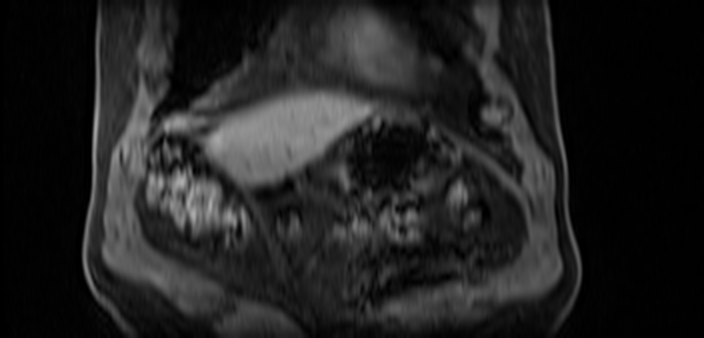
Gadoxetic acid (Gd-EOB-DTPA) enhanced liver MRI, hepatobiliary phase, coronal reformat.
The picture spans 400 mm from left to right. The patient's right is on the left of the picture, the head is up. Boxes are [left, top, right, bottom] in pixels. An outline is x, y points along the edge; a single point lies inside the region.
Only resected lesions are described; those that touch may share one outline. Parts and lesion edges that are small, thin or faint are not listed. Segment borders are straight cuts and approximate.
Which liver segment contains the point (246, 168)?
Segment III.
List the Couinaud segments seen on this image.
Segments II and III.